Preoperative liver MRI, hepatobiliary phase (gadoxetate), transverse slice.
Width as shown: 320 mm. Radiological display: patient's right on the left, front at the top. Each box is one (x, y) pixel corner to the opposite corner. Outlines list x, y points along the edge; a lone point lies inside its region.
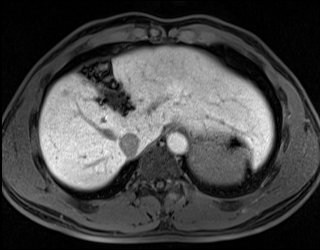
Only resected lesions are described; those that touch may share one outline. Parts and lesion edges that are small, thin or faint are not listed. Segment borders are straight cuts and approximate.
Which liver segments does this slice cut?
Couinaud segments I, II, IV, VII and VIII.
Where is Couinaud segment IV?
Outline 138,50 141,50 144,62 149,122 138,121 132,124 126,115 133,108 133,106 122,83 115,78 112,61 119,56.
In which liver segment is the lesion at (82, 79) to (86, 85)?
Couinaud segment VIII.
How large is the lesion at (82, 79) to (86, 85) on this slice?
About 7 mm.
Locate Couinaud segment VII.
Outline 41,113 118,138 118,146 125,157 123,163 109,180 96,187 81,188 64,182 51,171 43,155 40,143.
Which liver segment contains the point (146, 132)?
Couinaud segment I.
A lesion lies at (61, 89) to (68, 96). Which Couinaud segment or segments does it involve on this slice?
Couinaud segment VIII.